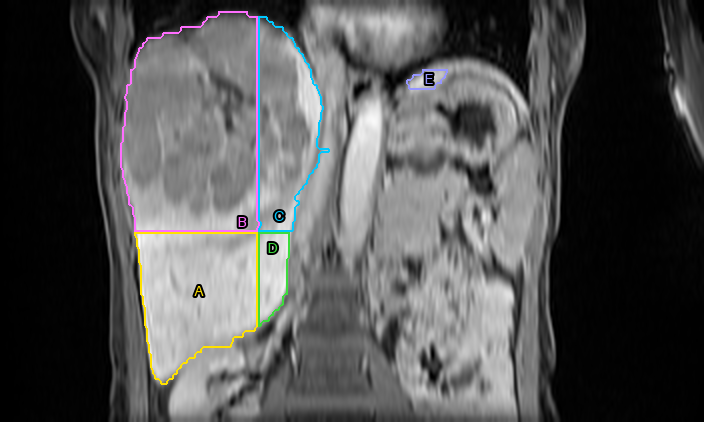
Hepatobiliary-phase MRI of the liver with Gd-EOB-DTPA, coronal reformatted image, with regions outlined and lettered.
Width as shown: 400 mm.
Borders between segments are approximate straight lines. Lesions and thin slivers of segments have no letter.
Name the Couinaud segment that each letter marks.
A: S6
B: S7
C: S8
D: S5
E: S2